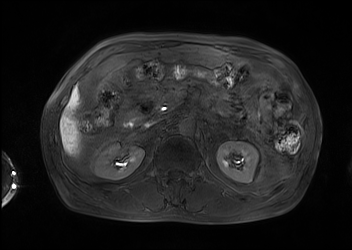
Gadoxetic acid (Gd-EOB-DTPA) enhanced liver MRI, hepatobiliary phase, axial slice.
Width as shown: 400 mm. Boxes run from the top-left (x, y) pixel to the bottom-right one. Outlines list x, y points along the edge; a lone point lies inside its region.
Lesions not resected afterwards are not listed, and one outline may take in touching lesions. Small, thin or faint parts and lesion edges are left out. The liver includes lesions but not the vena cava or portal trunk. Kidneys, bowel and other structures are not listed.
The liver occupies outline 75,88 78,94 78,99 74,109 70,114 77,133 77,146 76,151 71,153 64,147 61,132 61,118 63,112 70,102. Right back muscle group (paraspinal): (144, 195). The left back muscle group (paraspinal) lies at (208, 198).
No lesion that was later resected is cut by this slice.